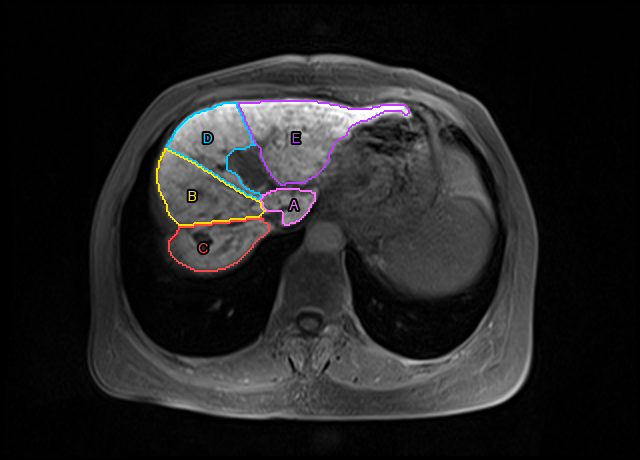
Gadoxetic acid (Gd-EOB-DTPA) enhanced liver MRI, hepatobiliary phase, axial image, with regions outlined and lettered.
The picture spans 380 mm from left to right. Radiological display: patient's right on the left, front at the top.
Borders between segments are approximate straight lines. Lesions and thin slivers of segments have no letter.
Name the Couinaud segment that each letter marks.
A: segment I
B: segment VIII
C: segment VII
D: segment IV
E: segment III